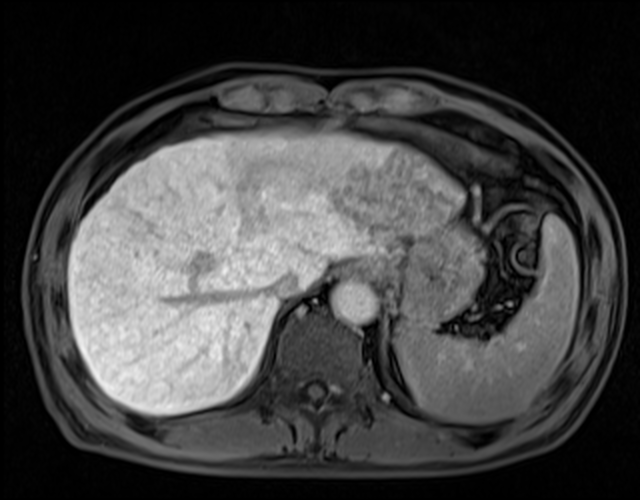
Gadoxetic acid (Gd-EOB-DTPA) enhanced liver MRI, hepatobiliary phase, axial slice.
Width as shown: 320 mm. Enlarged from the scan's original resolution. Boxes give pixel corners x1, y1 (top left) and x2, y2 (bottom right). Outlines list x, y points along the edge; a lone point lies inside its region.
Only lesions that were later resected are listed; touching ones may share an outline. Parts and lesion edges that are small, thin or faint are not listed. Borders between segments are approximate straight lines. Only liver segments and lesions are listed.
Segment I (caudate lobe) is seen at outline 282,248 307,250 321,258 327,267 315,283 300,289 293,275 284,275 279,279 268,275 264,260 270,252. Segment II (left lateral section, superior): outline 260,132 337,132 399,142 439,164 461,188 465,207 449,223 397,251 378,249 361,257 340,257 331,263 301,247 282,247 268,253 244,139 244,134. Segment IV (left medial section) occupies outline 220,134 243,134 267,248 265,259 110,187 132,164 166,146. Segment VII (right posterior section, superior) lies at outline 184,296 269,296 275,300 265,345 247,381 221,401 177,413 144,411 112,397 96,381 78,349 68,317 68,302. Segment VIII (right anterior section, superior) is seen at outline 106,186 263,260 267,275 275,276 277,281 267,295 255,297 68,299 68,258 76,226. Focal liver lesion: outline 398,144 439,164 465,198 427,237 397,251 346,243 320,193 307,205 280,205 266,197 267,233 245,247 236,245 236,184 250,164 293,156 345,176 354,162 383,166, in segment II with extension into segment IV, 118 mm across on this slice.